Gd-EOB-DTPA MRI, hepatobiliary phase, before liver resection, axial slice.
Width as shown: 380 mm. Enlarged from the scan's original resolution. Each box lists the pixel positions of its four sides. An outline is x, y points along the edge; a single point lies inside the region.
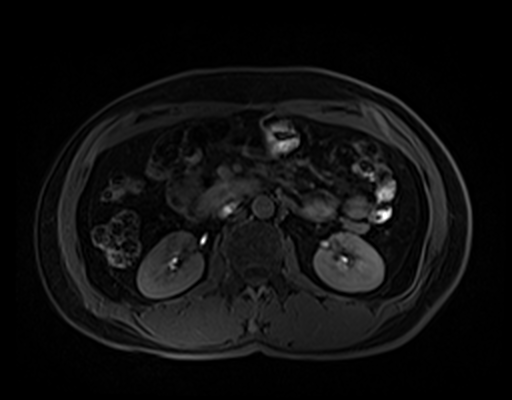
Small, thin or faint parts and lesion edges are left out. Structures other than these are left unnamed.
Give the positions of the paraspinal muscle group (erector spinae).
The right paraspinal muscle group (erector spinae) lies at left=140, top=298, right=255, bottom=345. Left paraspinal muscle group (erector spinae): left=262, top=294, right=373, bottom=347.